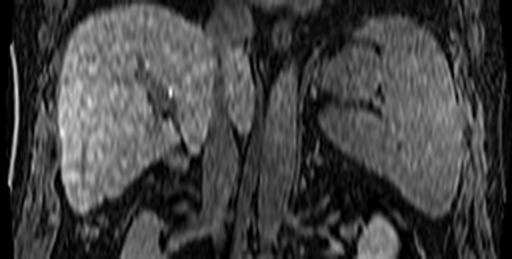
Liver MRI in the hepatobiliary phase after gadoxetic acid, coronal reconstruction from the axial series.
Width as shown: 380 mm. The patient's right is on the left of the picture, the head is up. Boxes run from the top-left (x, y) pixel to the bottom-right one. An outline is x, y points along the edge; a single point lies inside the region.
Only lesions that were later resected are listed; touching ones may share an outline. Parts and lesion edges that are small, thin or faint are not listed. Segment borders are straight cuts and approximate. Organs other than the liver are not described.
{"S1": "outline 211,89 213,94 213,108 211,110 211,120 207,128 204,128 202,124 202,110 204,108 204,102 206,97 and outline 228,49 243,49 251,74 253,112 246,133 241,133 230,120 224,99 222,57", "S5": "outline 60,97 146,97 153,116 175,130 178,128 176,97 205,97 201,110 203,136 196,145 189,145 180,137 145,165 121,193 103,197 87,209 74,209 62,180 62,138 58,124", "S8": "outline 140,0 182,16 188,24 196,24 211,37 217,67 207,95 171,96 166,88 153,88 145,96 60,96 64,57 78,25 103,8 138,4"}
This slice passes through no resected lesion.